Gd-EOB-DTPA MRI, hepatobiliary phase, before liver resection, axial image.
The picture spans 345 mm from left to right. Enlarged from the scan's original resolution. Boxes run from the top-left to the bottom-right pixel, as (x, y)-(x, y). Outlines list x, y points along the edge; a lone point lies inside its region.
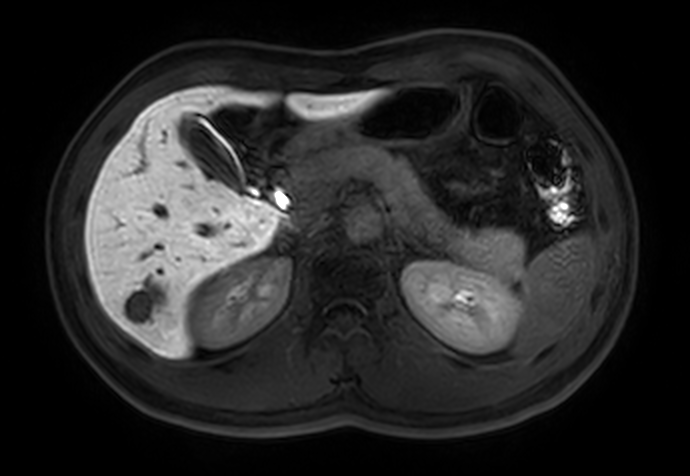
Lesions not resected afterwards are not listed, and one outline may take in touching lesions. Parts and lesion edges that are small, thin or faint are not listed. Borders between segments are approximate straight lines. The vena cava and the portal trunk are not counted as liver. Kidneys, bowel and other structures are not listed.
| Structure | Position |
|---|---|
| liver | outline (208, 86) (271, 96) (267, 103) (230, 101) (207, 111) (182, 111) (175, 129) (181, 147) (208, 180) (227, 186) (238, 196) (267, 204) (275, 214) (275, 225) (261, 249) (218, 267) (191, 288) (183, 318) (189, 344) (187, 353) (166, 357) (136, 339) (104, 309) (88, 267) (86, 214) (104, 162) (136, 118) (158, 100) and box (288, 90)-(379, 119) |
| spleen | (516, 234)-(595, 355) |
| right back muscle group (paraspinal) | (172, 346)-(339, 409) |
| left back muscle group (paraspinal) | (350, 342)-(503, 409) |
| focal liver lesion | (124, 284)-(165, 323); in Couinaud segment VI; longest diameter 24 mm here; hypointense relative to the liver |